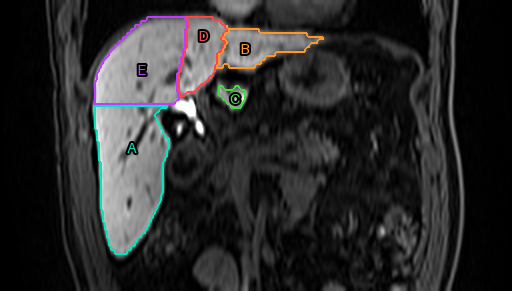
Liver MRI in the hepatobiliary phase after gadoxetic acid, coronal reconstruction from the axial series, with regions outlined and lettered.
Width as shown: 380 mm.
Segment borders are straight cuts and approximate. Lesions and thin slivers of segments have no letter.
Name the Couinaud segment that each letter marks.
A: segment V (right anterior section, inferior)
B: segment II (left lateral section, superior)
C: segment I (caudate lobe)
D: segment IV (left medial section)
E: segment VIII (right anterior section, superior)